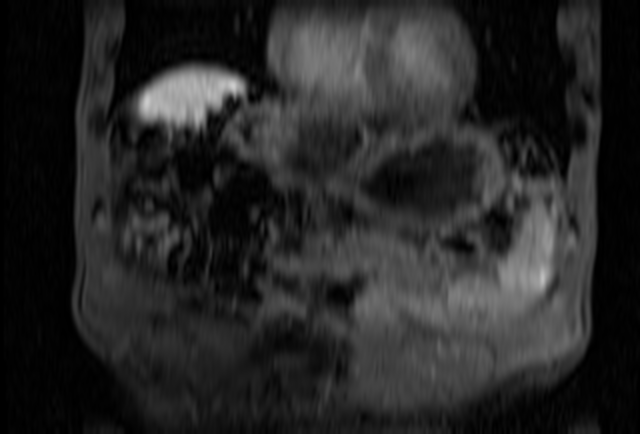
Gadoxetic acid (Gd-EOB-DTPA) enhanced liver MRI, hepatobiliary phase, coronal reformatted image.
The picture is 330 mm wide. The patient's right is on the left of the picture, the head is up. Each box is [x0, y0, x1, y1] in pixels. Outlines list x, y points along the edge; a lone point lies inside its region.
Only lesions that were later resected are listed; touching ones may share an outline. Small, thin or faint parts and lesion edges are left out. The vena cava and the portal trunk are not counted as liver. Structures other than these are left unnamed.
The liver lies at outline 183,61 216,61 219,68 234,68 247,83 245,100 227,101 218,114 209,116 202,128 138,128 135,141 128,130 138,128 132,110 140,89 146,88 161,68 180,68.